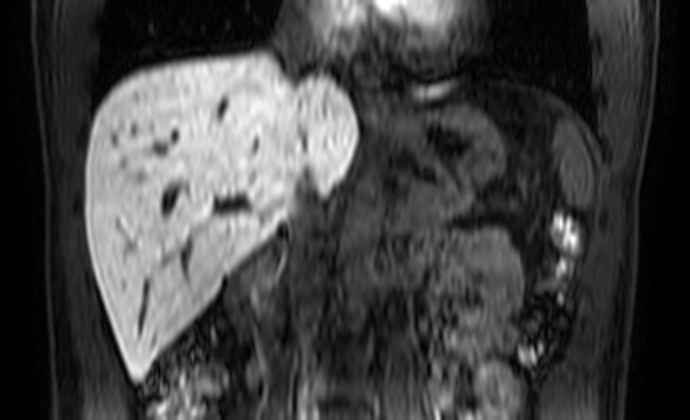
Gd-EOB-DTPA MRI, hepatobiliary phase, before liver resection, coronal reformatted image.
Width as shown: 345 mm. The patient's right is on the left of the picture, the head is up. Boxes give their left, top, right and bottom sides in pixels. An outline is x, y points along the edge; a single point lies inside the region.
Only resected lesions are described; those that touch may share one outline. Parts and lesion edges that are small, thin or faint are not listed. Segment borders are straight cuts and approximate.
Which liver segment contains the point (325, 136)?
Segment I.
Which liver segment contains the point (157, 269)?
Segment V.
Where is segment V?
Outline (86, 168) (281, 168) (283, 173) (285, 187) (273, 230) (223, 273) (211, 298) (168, 343) (157, 349) (140, 379) (133, 379) (128, 370) (94, 270) (86, 230).
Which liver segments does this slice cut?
Segments I, V and VIII.
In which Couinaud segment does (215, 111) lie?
Segment VIII.